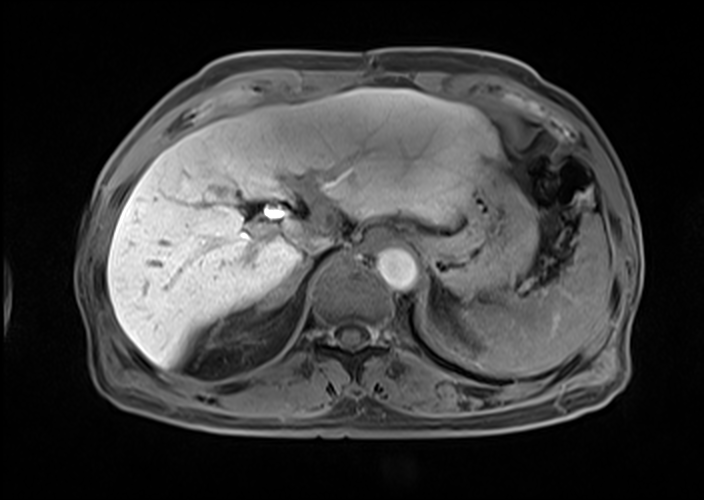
Gadoxetic acid (Gd-EOB-DTPA) enhanced liver MRI, hepatobiliary phase, axial image.
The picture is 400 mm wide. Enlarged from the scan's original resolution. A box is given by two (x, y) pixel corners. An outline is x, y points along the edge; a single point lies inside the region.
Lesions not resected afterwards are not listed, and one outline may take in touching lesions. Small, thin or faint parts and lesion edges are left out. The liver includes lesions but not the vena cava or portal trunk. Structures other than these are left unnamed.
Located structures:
- Liver: outline (352, 88) (411, 88) (475, 106) (495, 126) (501, 155) (479, 166) (457, 219) (445, 225) (426, 225) (409, 213) (358, 221) (317, 189) (293, 201) (232, 195) (242, 232) (260, 240) (281, 236) (301, 261) (267, 297) (198, 331) (167, 371) (154, 365) (120, 329) (106, 275) (108, 246) (138, 178) (202, 126) (272, 104) (315, 104)
- Spleen: outline (584, 214) (601, 218) (603, 251) (607, 252) (607, 283) (591, 325) (553, 361) (511, 369) (484, 363) (480, 359) (484, 346) (460, 325) (460, 314) (476, 306) (519, 304) (553, 286) (576, 253)
No lesion that was later resected is cut by this slice.